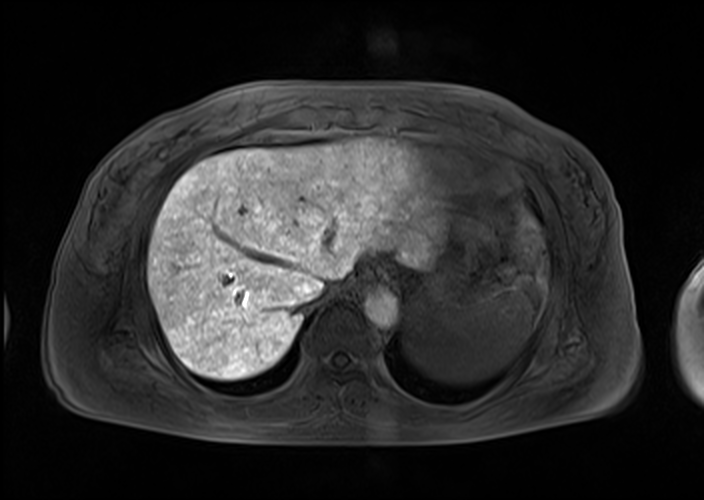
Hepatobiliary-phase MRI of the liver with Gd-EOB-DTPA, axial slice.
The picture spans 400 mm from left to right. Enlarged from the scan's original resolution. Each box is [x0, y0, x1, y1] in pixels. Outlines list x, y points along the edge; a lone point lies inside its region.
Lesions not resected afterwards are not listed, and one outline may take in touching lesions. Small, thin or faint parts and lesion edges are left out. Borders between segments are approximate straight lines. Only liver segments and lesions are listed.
{"segment I": "outline 334,264 349,264 351,271 343,279 326,279 324,272", "segment II": "[320, 138, 447, 269]", "segment IV": "outline 302,144 319,144 325,279 158,213 172,184 204,158 242,148", "segment VII": "outline 292,306 303,314 303,321 289,351 271,369 245,379 216,381 190,371 174,353 166,337 170,330", "segment VIII": "outline 158,214 313,274 325,282 325,291 299,307 292,305 162,331 148,291 148,236"}